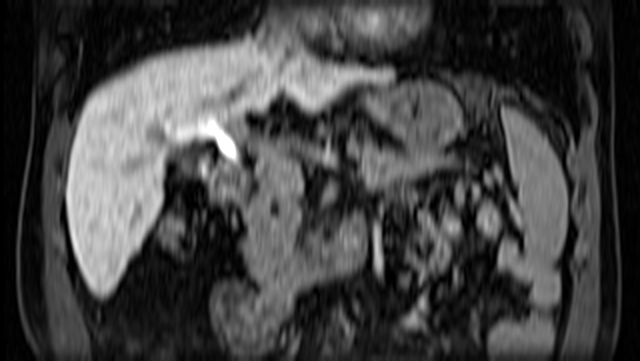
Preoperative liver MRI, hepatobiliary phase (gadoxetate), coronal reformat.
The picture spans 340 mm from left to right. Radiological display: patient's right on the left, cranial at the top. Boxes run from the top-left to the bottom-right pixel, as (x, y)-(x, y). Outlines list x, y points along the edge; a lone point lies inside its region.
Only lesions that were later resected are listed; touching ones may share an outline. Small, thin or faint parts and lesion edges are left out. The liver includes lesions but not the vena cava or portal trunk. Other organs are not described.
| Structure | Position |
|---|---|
| liver | outline (181, 45) (260, 45) (275, 56) (314, 56) (337, 68) (388, 68) (391, 77) (384, 84) (357, 78) (316, 112) (277, 95) (262, 112) (241, 112) (193, 129) (165, 153) (161, 207) (115, 286) (99, 298) (80, 269) (70, 235) (66, 187) (78, 125) (88, 97) (107, 79) |
| spleen | (506, 107)-(565, 264) |
No resected lesion lies on this slice.